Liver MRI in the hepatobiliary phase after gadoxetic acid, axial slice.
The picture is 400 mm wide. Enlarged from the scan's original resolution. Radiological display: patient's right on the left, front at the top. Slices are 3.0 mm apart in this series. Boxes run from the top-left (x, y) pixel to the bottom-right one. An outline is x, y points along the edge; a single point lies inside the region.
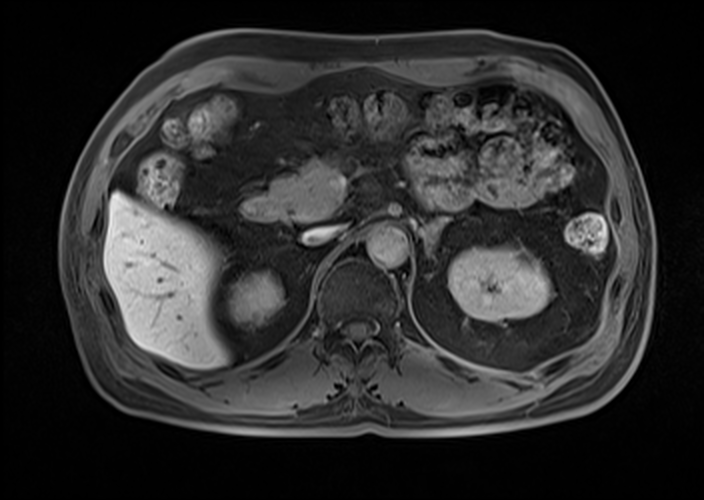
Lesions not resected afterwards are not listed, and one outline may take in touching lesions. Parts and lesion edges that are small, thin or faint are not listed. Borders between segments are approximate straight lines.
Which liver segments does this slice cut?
Segments V and VI.
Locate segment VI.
Outline 200,268 217,268 217,277 209,290 209,327 229,356 229,365 209,369 174,363 140,347 126,331 108,281 108,274.
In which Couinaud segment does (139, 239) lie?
Segment V.